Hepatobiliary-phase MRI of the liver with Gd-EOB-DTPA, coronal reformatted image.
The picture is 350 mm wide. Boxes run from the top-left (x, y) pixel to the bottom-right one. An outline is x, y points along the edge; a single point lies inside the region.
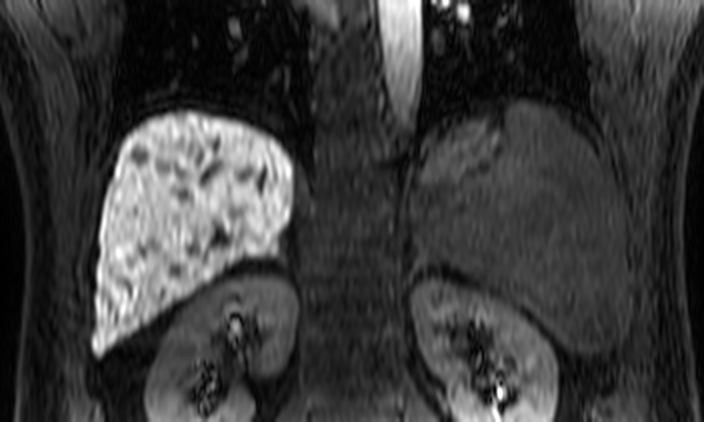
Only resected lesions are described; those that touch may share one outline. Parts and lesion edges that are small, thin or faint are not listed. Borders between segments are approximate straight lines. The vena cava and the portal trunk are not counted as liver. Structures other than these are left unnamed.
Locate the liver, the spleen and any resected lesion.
The liver lies at (90, 113) to (293, 357). The spleen occupies (418, 104) to (623, 353).
No resected lesion lies on this slice.